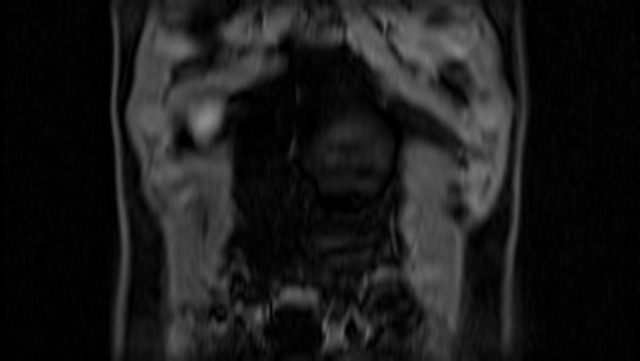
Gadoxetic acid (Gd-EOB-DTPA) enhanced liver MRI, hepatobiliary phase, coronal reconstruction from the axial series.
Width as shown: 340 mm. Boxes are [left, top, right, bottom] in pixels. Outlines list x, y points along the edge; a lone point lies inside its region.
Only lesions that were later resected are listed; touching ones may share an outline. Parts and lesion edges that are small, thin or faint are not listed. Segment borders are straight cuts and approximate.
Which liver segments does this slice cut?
S4.
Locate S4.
(204, 120).